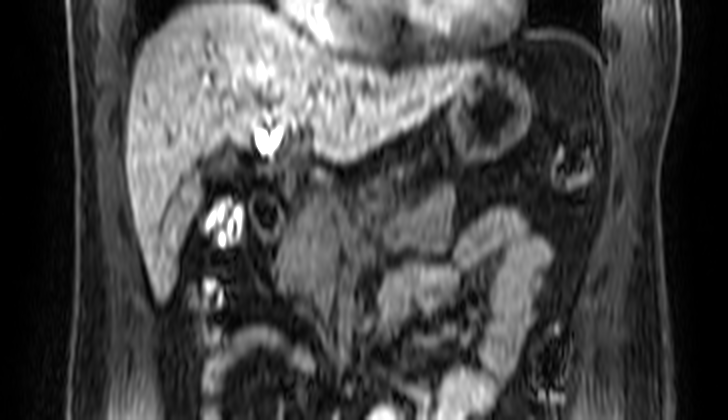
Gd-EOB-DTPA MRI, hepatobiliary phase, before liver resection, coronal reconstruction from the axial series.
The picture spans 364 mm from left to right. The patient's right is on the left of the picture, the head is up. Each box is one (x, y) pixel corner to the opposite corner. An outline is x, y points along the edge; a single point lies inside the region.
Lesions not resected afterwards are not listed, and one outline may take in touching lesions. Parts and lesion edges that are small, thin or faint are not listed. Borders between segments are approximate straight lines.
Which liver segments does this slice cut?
Segments II, III, IV, V and VIII.
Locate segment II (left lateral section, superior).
Outline 316,52 329,60 366,64 385,72 446,64 449,60 476,60 481,70 408,127 314,127 310,119 302,117 316,70.
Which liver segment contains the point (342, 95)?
Segment II (left lateral section, superior).